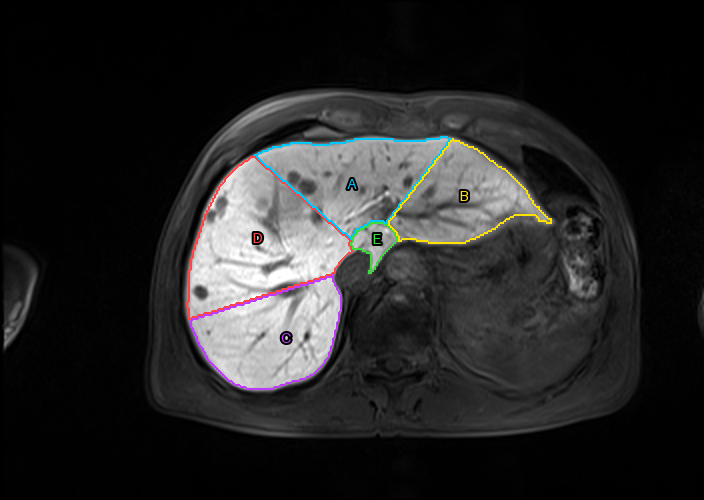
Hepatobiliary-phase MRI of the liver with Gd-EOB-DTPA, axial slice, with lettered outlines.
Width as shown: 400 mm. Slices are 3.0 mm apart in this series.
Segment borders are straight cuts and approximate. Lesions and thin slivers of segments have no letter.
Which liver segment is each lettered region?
A: Couinaud segment IV
B: Couinaud segment II
C: Couinaud segment VII
D: Couinaud segment VIII
E: Couinaud segment I